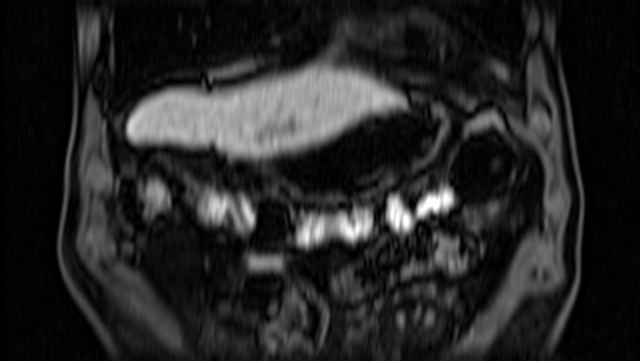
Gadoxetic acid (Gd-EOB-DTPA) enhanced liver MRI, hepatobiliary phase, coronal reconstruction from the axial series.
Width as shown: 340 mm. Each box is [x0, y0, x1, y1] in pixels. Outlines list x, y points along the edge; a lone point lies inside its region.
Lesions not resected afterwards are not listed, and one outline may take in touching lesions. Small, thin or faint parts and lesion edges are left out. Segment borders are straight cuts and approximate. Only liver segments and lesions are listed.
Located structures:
- S2: outline 303,68 360,68 379,85 394,85 409,105 383,106 380,112 353,117 349,128 332,140 216,140 217,135 250,130 272,113 280,105 280,91 290,88 290,74
- S3: outline 216,141 325,141 325,145 313,146 310,151 295,151 292,157 227,157 224,151 216,150
- S4: outline 275,73 289,74 289,88 279,91 279,105 250,129 239,129 236,134 217,134 215,146 175,146 172,140 130,139 134,108 151,90 162,90 165,85 226,90 229,85 262,85